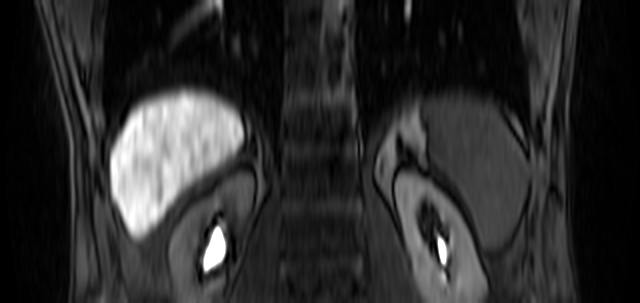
Gadoxetic acid (Gd-EOB-DTPA) enhanced liver MRI, hepatobiliary phase, coronal reconstruction from the axial series.
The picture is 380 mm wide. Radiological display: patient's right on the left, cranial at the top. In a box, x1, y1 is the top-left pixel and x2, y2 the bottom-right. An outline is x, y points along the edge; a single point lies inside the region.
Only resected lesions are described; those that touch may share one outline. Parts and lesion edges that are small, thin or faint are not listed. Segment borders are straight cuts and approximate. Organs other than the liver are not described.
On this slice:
- Couinaud segment VI: outline 129,121 238,121 241,127 241,140 233,155 226,156 212,171 205,171 188,186 183,186 145,236 132,236 112,195 112,152
- Couinaud segment VII: outline 171,91 206,91 209,96 230,106 237,120 130,120 132,112 143,101 154,101 157,96 168,96
This slice passes through no resected lesion.